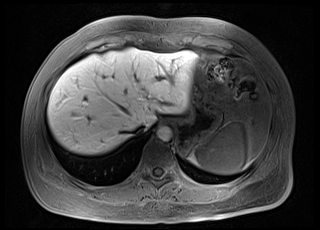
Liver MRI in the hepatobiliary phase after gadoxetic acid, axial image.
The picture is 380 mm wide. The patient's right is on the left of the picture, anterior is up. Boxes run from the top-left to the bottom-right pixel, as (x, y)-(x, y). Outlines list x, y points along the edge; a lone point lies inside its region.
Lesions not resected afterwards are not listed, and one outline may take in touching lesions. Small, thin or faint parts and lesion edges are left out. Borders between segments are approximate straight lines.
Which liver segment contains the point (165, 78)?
Segment II.
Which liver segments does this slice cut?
Segments I, II, IV, VII and VIII.
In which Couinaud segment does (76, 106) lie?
Segment VIII.
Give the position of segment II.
Outline (132, 48) (154, 53) (176, 53) (181, 51) (189, 51) (195, 54) (196, 57) (191, 70) (187, 104) (181, 112) (165, 113) (157, 111) (154, 113) (146, 113).